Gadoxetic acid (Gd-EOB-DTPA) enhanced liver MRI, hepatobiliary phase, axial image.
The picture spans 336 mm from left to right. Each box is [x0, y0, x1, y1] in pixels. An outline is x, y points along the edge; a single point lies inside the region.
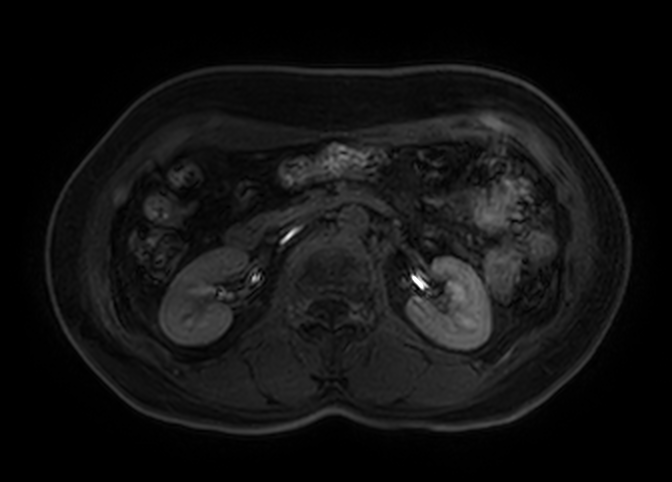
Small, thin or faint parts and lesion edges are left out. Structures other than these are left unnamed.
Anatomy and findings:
- Right back muscle group (paraspinal): [196, 338, 323, 405]
- Left back muscle group (paraspinal): [346, 344, 477, 405]